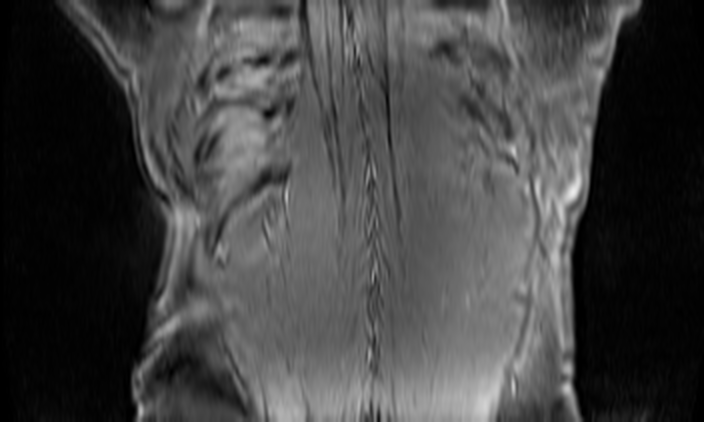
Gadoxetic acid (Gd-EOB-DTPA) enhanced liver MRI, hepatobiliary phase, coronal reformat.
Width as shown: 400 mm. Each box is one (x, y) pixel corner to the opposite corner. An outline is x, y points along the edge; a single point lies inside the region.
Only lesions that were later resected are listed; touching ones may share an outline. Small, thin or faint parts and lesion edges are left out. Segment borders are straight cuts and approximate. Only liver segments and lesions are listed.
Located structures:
- Segment VII: (234, 162)